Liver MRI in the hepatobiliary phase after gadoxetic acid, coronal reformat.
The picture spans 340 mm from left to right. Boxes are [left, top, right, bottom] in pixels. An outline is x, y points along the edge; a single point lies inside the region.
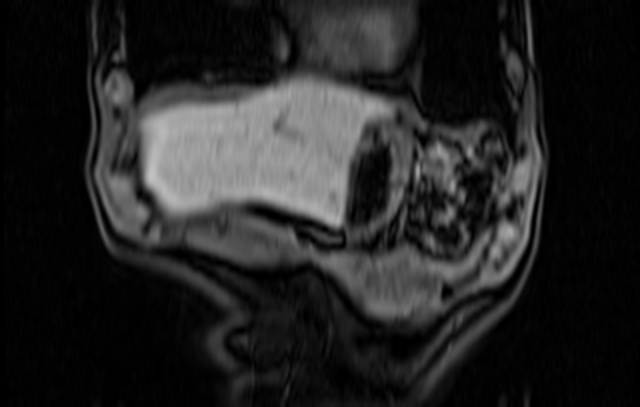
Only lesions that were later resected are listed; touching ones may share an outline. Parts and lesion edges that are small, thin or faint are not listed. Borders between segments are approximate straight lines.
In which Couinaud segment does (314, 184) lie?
Segment III.
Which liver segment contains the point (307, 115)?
Segment II.
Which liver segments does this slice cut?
Segments II, III and IV.
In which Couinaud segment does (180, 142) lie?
Segment IV.